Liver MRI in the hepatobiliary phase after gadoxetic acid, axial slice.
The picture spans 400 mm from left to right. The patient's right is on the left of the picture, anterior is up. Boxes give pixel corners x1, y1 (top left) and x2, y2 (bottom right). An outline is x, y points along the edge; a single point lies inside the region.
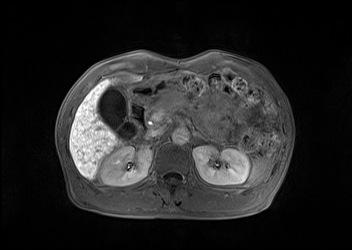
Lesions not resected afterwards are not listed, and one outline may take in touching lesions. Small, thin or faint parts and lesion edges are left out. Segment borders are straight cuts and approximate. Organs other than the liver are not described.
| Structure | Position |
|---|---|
| segment IV (left medial section) | outline 105,79 108,79 111,82 111,83 103,91 101,92 100,91 97,90 97,89 95,87 100,82 102,82 |
| segment V (right anterior section, inferior) | x1=70 y1=88 x2=115 y2=155 |
| segment VI (right posterior section, inferior) | outline 112,144 114,144 98,160 94,178 89,179 85,177 77,168 72,156 |